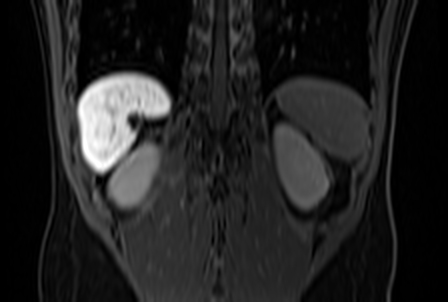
Preoperative liver MRI, hepatobiliary phase (gadoxetate), coronal reformatted image.
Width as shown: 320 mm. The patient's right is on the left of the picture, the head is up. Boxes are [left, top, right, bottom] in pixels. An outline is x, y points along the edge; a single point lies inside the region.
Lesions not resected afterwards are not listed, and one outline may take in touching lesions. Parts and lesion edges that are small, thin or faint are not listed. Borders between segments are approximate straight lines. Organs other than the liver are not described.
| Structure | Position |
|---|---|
| segment VI | [80, 117, 147, 171] |
| segment VII | [78, 76, 169, 117] |
| hepatic lesion | [126, 109, 147, 129]; lying in segment VI, extending into segment VII; measuring 17 mm on this slice; hypointense to the surrounding liver |